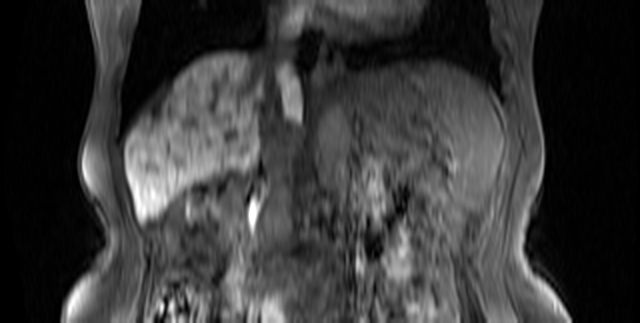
Gd-EOB-DTPA MRI, hepatobiliary phase, before liver resection, coronal reconstruction from the axial series.
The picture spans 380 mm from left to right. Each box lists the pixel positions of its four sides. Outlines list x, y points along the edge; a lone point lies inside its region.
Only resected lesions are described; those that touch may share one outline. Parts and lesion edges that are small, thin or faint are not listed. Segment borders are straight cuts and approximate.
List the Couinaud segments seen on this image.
S1, S5, S7 and S8.
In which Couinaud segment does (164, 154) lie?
S5.
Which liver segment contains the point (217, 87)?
S8.